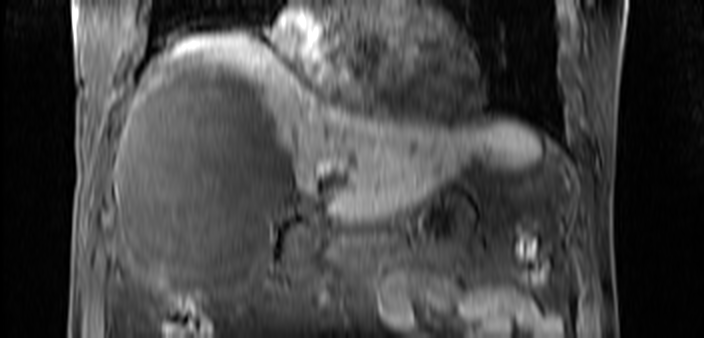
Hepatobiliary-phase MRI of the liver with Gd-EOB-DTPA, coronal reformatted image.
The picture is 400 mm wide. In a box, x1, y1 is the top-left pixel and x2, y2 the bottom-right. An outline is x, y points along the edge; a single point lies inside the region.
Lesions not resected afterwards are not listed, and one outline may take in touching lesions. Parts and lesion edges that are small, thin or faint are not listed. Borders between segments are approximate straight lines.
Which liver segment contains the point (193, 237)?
Segment V.
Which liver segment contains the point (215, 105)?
Segment VIII.
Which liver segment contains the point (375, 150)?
Segment II.
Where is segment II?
x1=336 y1=116 x2=545 y2=179.
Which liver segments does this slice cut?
Segments II, III, IV, V and VIII.
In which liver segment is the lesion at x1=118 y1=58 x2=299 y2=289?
Segments V and VIII.
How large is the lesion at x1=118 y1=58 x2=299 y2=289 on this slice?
About 135 mm.